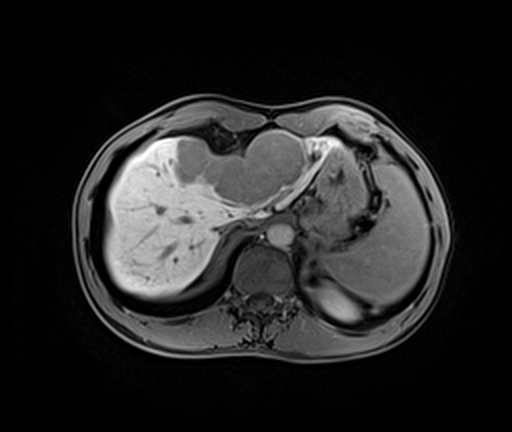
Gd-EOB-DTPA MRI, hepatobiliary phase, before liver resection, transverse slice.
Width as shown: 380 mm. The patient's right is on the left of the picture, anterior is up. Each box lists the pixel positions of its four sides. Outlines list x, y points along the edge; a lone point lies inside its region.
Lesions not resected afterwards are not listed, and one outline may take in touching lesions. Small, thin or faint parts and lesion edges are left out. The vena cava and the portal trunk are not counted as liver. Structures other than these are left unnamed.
The liver lies at left=106, top=130, right=335, bottom=297. The spleen is seen at outline (378, 164) (391, 164) (411, 178) (427, 218) (427, 257) (413, 285) (403, 295) (385, 303) (370, 303) (338, 287) (322, 258) (355, 250) (390, 209) (386, 190) (372, 177) (372, 170). The liver lesion lies at left=178, top=130, right=303, bottom=203, measuring 96 mm on this slice, darker than the surrounding parenchyma.